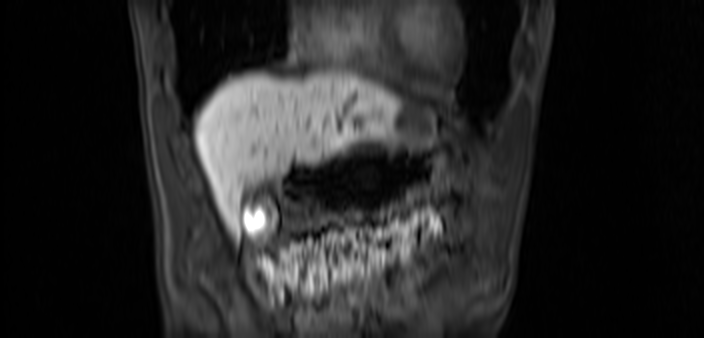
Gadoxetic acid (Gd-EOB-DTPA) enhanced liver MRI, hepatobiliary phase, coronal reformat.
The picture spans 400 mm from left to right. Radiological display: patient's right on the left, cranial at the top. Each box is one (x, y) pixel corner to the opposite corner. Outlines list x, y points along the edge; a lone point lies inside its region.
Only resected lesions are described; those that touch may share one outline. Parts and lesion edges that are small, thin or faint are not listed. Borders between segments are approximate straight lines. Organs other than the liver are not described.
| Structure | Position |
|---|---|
| segment II (left lateral section, superior) | outline 349,69 356,69 365,79 372,79 375,85 385,85 401,100 420,100 423,106 436,106 437,120 318,120 327,106 336,106 339,100 346,98 |
| segment III (left lateral section, inferior) | outline 317,121 437,121 437,135 423,136 420,142 356,142 346,152 329,157 326,163 307,163 304,168 297,168 296,149 312,146 314,138 310,128 |
| segment IV (left medial section) | outline 303,69 344,69 347,93 317,117 311,146 295,149 282,179 243,186 235,242 198,157 214,151 208,138 220,125 218,91 232,88 234,74 302,79 |
| segment VIII (right anterior section, superior) | outline 229,74 233,74 231,88 217,91 223,101 221,109 215,112 219,125 209,128 211,135 207,138 207,146 213,151 197,153 190,128 202,109 202,96 |
| focal liver lesion | (392, 100) to (437, 142); lying in segments II and III; 31 mm across on this slice; hypointense to the surrounding liver |